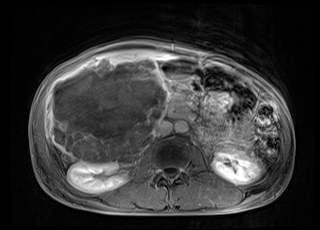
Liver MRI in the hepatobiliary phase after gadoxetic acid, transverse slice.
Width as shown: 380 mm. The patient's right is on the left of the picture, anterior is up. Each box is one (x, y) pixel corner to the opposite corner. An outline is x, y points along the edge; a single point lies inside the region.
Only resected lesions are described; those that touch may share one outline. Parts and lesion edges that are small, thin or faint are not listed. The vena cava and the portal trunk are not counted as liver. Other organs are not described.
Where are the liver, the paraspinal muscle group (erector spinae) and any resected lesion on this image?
The liver lies at outline 139,49 160,50 178,55 174,58 158,59 162,76 169,89 170,102 148,148 132,164 120,164 117,161 91,164 84,160 77,161 72,156 55,148 48,141 45,128 45,111 48,95 53,84 63,75 75,70 93,55. Right paraspinal muscle group (erector spinae): outline 141,185 148,185 151,189 154,190 162,190 165,193 165,206 161,209 126,207 108,203 105,200 106,197 110,194 118,194 126,189. The left paraspinal muscle group (erector spinae) lies at outline 192,181 213,185 216,187 238,189 241,193 241,199 228,206 202,206 199,209 183,209 177,206 176,193 181,187 189,187. The focal liver lesion occupies outline 105,56 114,66 121,61 152,59 154,71 161,78 167,94 166,109 153,130 153,140 132,164 77,161 59,144 50,142 46,134 45,111 55,82 79,71 94,57, measuring 158 mm on this slice, hypointense to the surrounding liver.